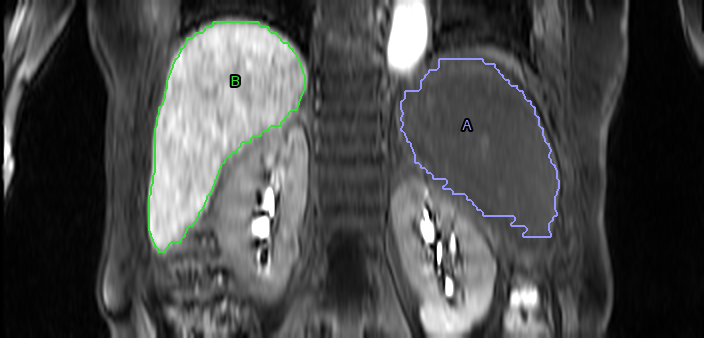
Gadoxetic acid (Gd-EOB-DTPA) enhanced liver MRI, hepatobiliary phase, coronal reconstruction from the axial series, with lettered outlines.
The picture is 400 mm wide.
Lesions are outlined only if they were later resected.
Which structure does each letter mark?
A: spleen
B: liver